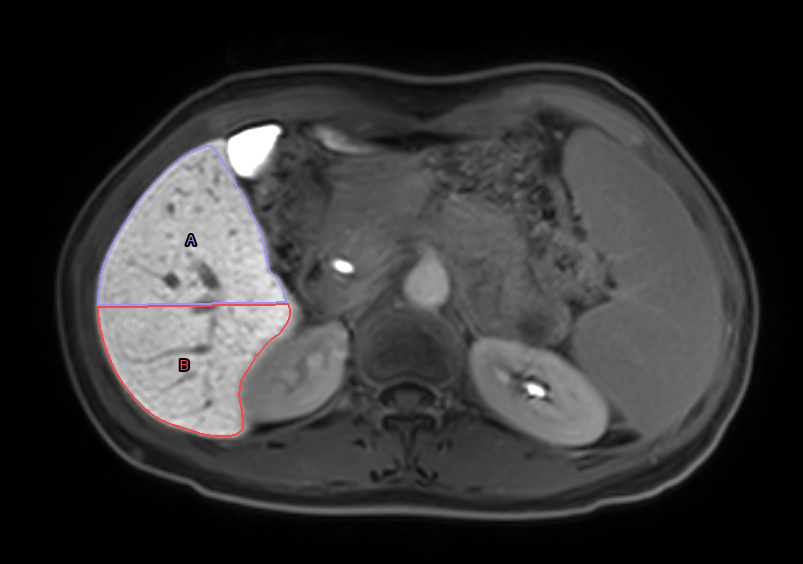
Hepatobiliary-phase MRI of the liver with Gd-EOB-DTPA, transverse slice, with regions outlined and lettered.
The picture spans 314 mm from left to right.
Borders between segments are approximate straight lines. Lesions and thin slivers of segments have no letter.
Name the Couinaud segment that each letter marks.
A: S5
B: S6